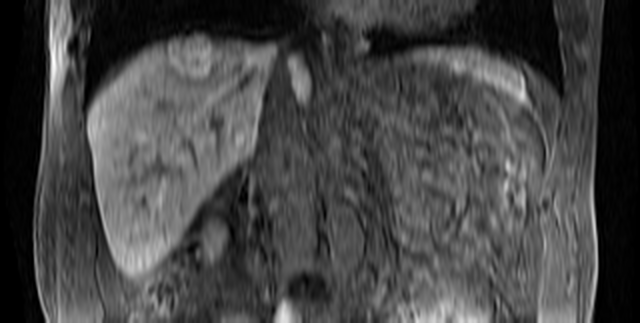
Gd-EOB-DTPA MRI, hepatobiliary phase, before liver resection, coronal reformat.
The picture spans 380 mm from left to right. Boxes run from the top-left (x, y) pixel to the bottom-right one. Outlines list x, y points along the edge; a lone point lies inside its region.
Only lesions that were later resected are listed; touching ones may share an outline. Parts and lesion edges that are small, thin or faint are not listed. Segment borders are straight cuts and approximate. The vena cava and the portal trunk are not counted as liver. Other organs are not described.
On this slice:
- Liver: box (88, 30) to (269, 277) and box (292, 61) to (311, 100) and outline 395,50 488,50 491,56 515,56 514,60 504,60 503,64 521,66 517,74 523,77 523,94 527,99 521,100 512,90 505,90 494,80 477,80 475,70 451,70 447,60 395,60
- Spleen: outline 507,106 516,106 519,111 524,111 527,119 533,122 535,129 539,132 539,139 543,142 540,166 530,165 528,160 530,147 528,145 520,145 518,140 512,139 512,122 508,119
- Hepatic lesion: (164, 30) to (225, 80); in segment VII; measuring 38 mm on this slice